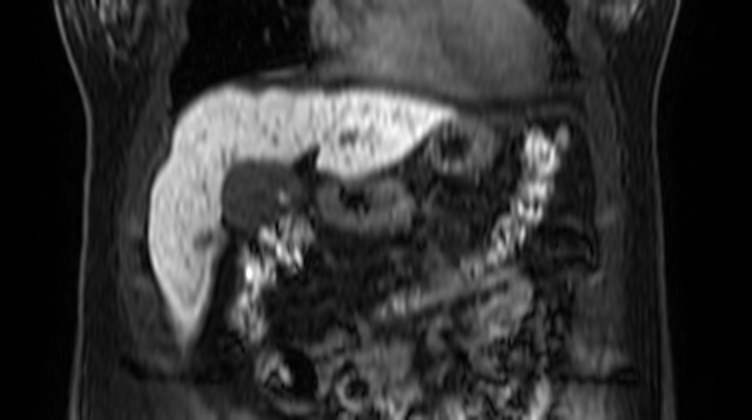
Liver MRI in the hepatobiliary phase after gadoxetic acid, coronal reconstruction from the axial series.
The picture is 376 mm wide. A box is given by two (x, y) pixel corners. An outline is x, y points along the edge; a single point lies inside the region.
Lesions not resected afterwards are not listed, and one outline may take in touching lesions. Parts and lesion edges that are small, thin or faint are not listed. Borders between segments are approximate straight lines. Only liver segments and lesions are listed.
Segment II is seen at (328, 88)-(453, 139). Segment III: (316, 140)-(417, 179). Segment IV is seen at (214, 88)-(337, 167). Segment V: (148, 172)-(229, 327). Segment VIII: outline (209, 92) (215, 92) (217, 154) (227, 167) (224, 171) (162, 171) (170, 158) (178, 121). The liver lesion lies at (194, 232)-(219, 243), lying in segment V, measuring 12 mm on this slice, hypointense to the surrounding liver.